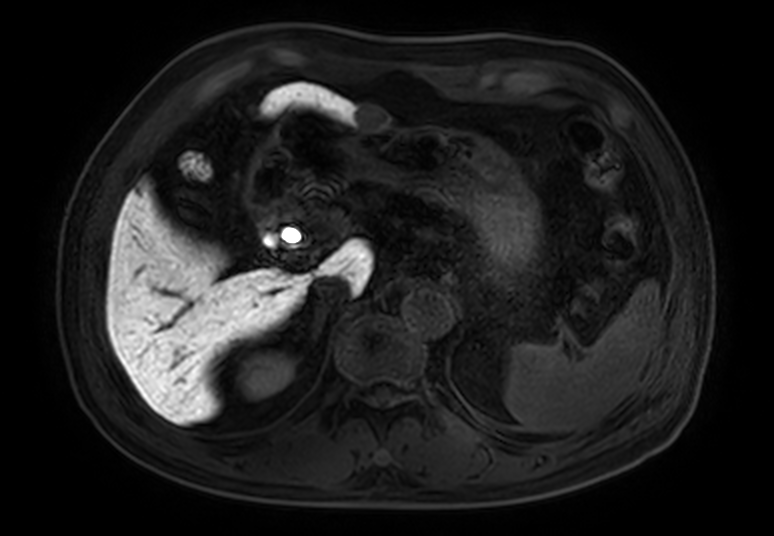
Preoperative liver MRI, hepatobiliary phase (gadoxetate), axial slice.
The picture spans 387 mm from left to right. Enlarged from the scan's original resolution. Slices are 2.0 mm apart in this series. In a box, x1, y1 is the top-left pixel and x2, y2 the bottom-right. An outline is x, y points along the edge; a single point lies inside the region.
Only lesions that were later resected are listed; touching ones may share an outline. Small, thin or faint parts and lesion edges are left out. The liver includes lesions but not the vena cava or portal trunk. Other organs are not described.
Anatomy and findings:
- Liver: outline 146,176 169,225 194,244 207,246 221,256 222,278 273,268 303,276 309,282 301,299 295,305 292,299 277,319 232,341 211,358 205,377 213,409 211,415 195,423 172,423 161,413 154,413 132,387 112,347 108,325 112,244 124,204 and outline 286,82 305,82 312,86 319,86 340,100 353,104 356,108 360,106 381,108 391,116 391,121 381,131 360,131 352,129 350,127 352,124 345,117 340,117 325,107 312,107 303,103 284,103 269,117 266,117 264,104 268,96 274,88 and outline 348,244 363,244 371,252 371,277 361,293 352,293 341,279 320,275 322,264
- Spleen: outline 648,278 659,286 651,347 629,393 617,405 577,429 530,429 508,411 508,360 518,348 583,352 618,321 632,294
This slice passes through no resected lesion.